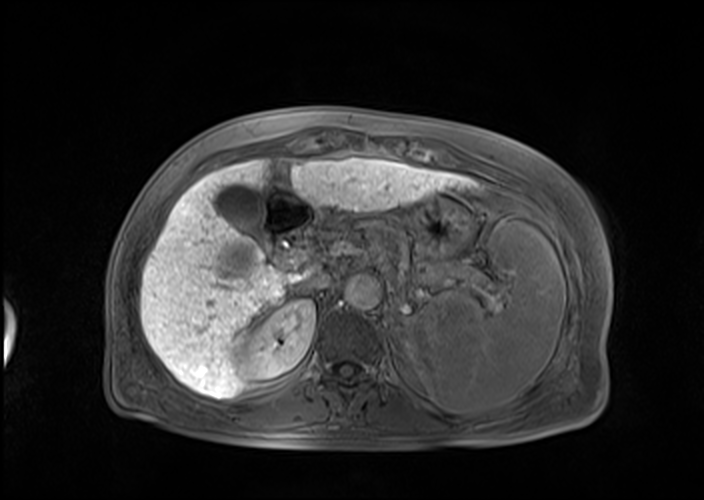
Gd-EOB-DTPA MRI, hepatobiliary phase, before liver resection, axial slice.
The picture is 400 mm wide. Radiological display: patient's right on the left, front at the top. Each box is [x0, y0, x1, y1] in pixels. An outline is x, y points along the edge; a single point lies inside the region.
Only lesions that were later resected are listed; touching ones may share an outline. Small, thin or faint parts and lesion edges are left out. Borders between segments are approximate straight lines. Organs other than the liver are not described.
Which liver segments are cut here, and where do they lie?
Couinaud segment III lies at outline 302,160 403,162 461,174 473,178 477,185 473,189 420,197 393,211 354,213 326,207 325,203 308,201 294,193 290,174 294,164. Couinaud segment IV: outline 252,160 265,160 265,163 269,166 263,185 259,187 246,187 245,185 224,187 213,196 213,205 192,191 192,188 197,186 200,180 203,180 208,174 224,168 251,164. Couinaud segment V: outline 190,190 215,206 228,224 233,224 238,232 255,242 263,259 279,270 283,283 140,309 140,284 144,283 148,258 156,249 156,242 176,202. Couinaud segment VI lies at outline 272,284 283,284 277,301 266,301 233,336 231,363 239,387 227,399 204,395 170,373 158,359 146,337 144,324 140,323 140,310 144,308 171,306. Hepatic lesion: outline 226,242 247,242 257,250 259,261 249,277 226,281 214,271 212,258 216,250, in Couinaud segment V, measuring 28 mm on this slice, hypointense to the surrounding liver.